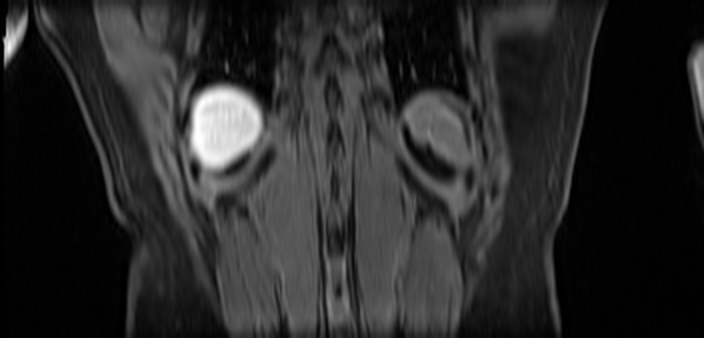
Preoperative liver MRI, hepatobiliary phase (gadoxetate), coronal reformat.
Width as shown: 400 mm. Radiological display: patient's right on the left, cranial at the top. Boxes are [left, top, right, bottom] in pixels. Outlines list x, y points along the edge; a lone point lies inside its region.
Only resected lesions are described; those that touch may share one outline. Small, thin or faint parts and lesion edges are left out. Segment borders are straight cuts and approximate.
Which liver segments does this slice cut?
Segments VI and VII.
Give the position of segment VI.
Outline 191,132 259,132 259,135 249,151 235,157 232,163 225,163 222,168 203,168 190,151 188,138.
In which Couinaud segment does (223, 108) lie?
Segment VII.
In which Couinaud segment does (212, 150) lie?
Segment VI.